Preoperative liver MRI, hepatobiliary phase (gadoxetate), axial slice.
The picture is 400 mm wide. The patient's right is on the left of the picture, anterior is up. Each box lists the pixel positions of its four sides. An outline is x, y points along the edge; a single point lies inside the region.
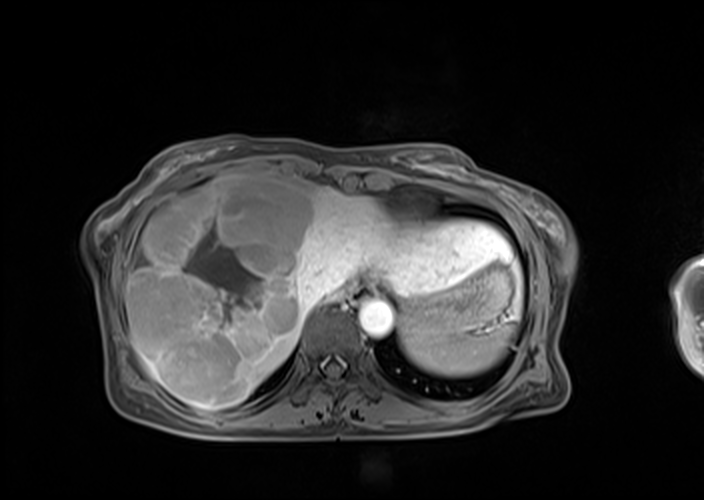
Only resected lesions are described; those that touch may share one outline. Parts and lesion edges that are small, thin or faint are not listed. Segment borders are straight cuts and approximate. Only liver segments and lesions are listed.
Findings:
- S2: outline (388, 216) (404, 230) (427, 230) (428, 224) (441, 224) (454, 218) (495, 226) (513, 248) (511, 265) (494, 259) (445, 291) (409, 297) (396, 293) (394, 286) (375, 269) (362, 267) (348, 275)
- S4: outline (318, 190) (331, 190) (350, 198) (371, 196) (387, 214) (347, 277) (344, 277)
- S7: outline (136, 258) (307, 314) (295, 347) (241, 403) (217, 411) (198, 411) (190, 407) (144, 373) (130, 343) (124, 290)
- S8: outline (220, 174) (281, 176) (317, 190) (345, 278) (341, 285) (326, 293) (307, 313) (302, 313) (138, 259) (136, 256) (142, 247) (140, 236) (150, 216) (169, 204) (172, 198) (181, 198)
- Liver lesion: outline (246, 176) (297, 180) (309, 186) (317, 200) (319, 217) (301, 264) (301, 323) (279, 361) (252, 383) (243, 397) (223, 405) (206, 405) (172, 389) (146, 363) (130, 331) (128, 280) (144, 245) (146, 228) (162, 208) (222, 180); located in S7 and S8; measuring 139 mm on this slice; hypointense to the surrounding liver